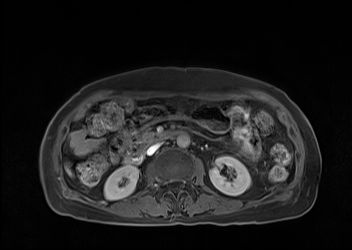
Hepatobiliary-phase MRI of the liver with Gd-EOB-DTPA, transverse slice.
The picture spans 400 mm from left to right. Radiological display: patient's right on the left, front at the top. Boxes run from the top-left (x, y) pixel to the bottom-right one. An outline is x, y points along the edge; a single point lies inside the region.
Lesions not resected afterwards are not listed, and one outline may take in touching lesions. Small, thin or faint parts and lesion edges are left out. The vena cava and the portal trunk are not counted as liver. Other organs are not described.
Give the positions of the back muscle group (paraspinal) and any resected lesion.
The right back muscle group (paraspinal) is seen at (111, 196) to (173, 216). The left back muscle group (paraspinal) is seen at (182, 195) to (241, 215).
This slice passes through no resected lesion.